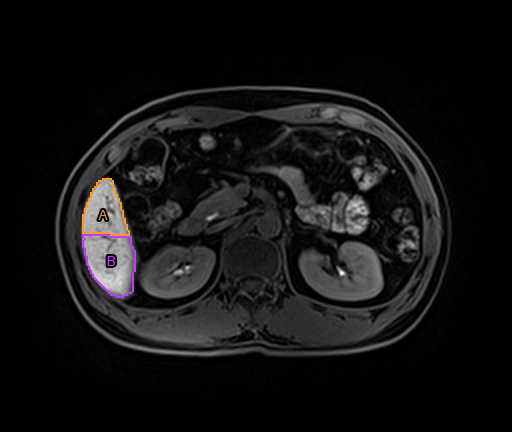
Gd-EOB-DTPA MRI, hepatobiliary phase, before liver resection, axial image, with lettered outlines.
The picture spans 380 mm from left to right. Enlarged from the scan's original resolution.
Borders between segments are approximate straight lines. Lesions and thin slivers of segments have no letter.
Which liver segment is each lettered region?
A: segment V (right anterior section, inferior)
B: segment VI (right posterior section, inferior)